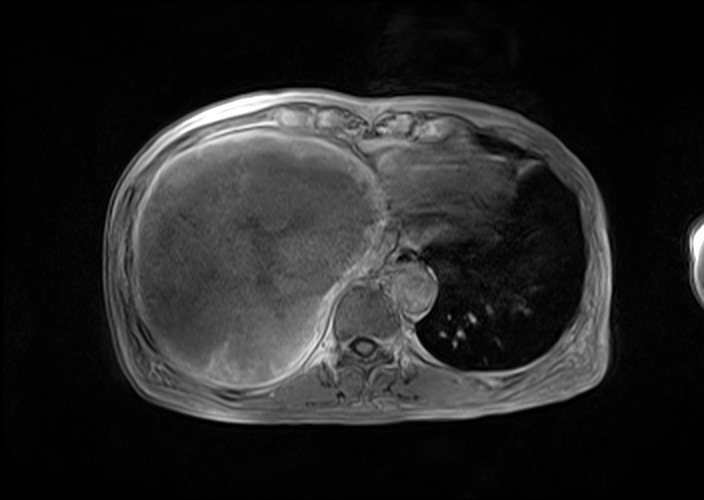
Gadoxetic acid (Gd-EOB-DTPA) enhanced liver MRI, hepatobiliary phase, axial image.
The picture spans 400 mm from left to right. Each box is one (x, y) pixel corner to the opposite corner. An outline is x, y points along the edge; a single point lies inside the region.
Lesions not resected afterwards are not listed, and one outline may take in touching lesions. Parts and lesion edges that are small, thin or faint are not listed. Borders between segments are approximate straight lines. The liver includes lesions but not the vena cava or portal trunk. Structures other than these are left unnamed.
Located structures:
- Liver: (132, 128) to (383, 385)
- Hepatic lesion: (140, 132) to (377, 385); lying in segment VIII, partly also segments VII and IV; 154 mm across on this slice